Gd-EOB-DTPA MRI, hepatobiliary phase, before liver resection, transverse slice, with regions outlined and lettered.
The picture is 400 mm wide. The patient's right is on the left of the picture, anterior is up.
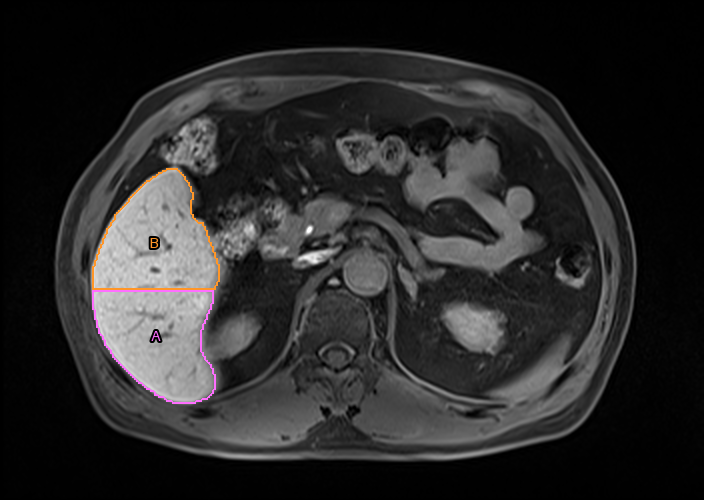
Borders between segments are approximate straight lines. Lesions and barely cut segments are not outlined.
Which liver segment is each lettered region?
A: S6
B: S5